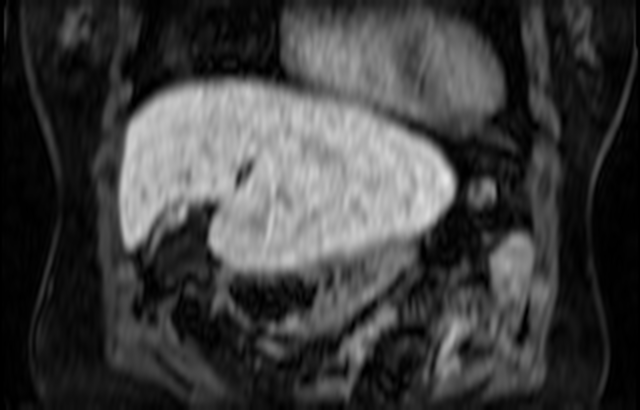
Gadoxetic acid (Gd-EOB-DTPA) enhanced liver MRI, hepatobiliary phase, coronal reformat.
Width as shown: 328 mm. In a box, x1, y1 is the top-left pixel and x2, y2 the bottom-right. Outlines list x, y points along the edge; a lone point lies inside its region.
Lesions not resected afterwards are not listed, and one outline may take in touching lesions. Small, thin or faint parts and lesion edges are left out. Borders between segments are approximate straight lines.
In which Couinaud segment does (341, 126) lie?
S2.
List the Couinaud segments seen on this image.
S2, S3, S4, S5 and S8.
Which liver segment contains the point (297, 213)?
S3.
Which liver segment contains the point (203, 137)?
S4.